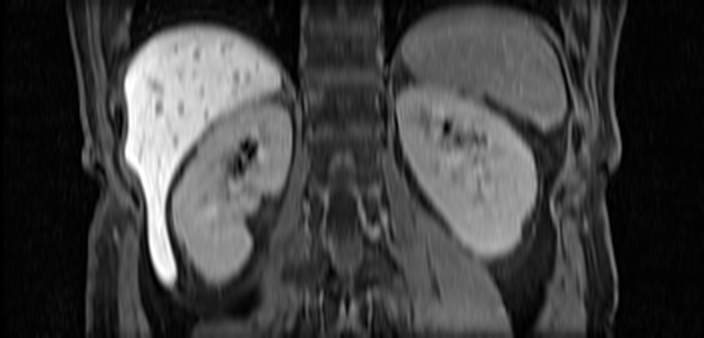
Liver MRI in the hepatobiliary phase after gadoxetic acid, coronal reformatted image.
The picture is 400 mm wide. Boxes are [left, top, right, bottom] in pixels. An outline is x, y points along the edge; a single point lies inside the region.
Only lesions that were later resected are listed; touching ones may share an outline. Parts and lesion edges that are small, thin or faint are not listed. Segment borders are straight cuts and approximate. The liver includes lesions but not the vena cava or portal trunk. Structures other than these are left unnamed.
The liver lies at outline 177,26 216,26 219,32 236,32 277,64 281,83 256,105 229,105 179,159 165,202 165,230 177,267 173,283 163,284 148,246 148,207 142,180 124,157 130,109 124,80 134,54 144,43 163,32 174,32. The spleen lies at outline 438,11 517,11 525,21 532,21 557,59 559,88 565,101 561,120 554,126 537,126 532,115 521,115 505,105 482,83 442,83 440,78 419,78 413,73 404,56 410,33.